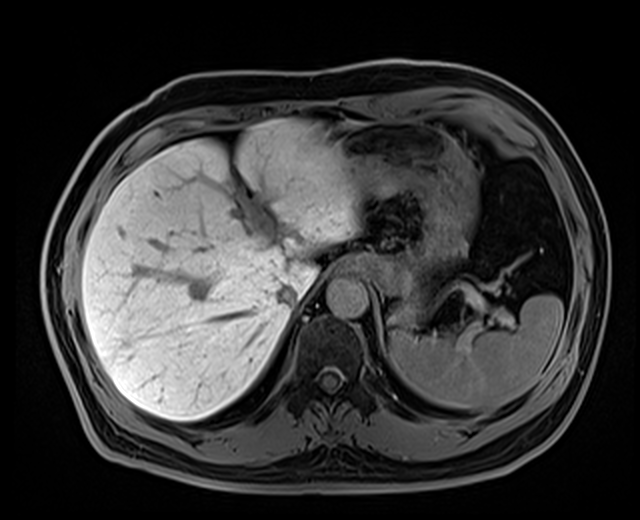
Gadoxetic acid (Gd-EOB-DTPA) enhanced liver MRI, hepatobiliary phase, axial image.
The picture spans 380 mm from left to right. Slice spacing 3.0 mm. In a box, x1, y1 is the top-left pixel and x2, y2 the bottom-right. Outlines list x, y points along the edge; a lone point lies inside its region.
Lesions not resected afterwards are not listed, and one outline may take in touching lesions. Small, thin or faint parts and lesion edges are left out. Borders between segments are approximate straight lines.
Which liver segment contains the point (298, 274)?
Segment I.
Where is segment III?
Outline 288,118 315,124 339,148 357,198 355,233 301,259 288,257 284,247 284,226 248,185 236,165 236,150 250,126.
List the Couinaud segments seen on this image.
Segments I, III, IV, VII and VIII.
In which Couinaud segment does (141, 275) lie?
Segment VIII.
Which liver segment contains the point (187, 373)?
Segment VII.